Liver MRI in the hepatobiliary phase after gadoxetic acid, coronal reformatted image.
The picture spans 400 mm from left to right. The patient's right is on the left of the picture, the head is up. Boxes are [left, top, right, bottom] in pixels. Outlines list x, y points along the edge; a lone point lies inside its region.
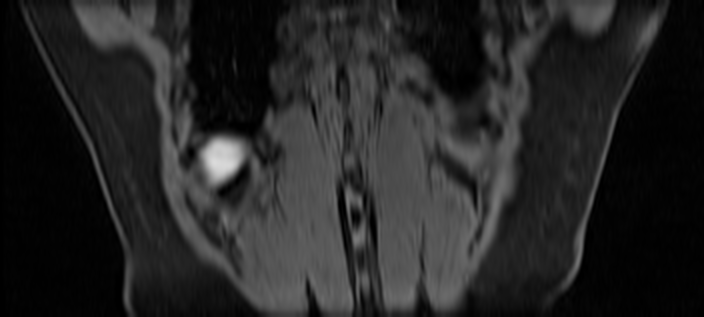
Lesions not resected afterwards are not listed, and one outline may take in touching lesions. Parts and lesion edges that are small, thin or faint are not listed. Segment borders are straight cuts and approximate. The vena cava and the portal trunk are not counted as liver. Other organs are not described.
The liver is seen at [206, 143, 239, 179].
No lesion that was later resected is cut by this slice.